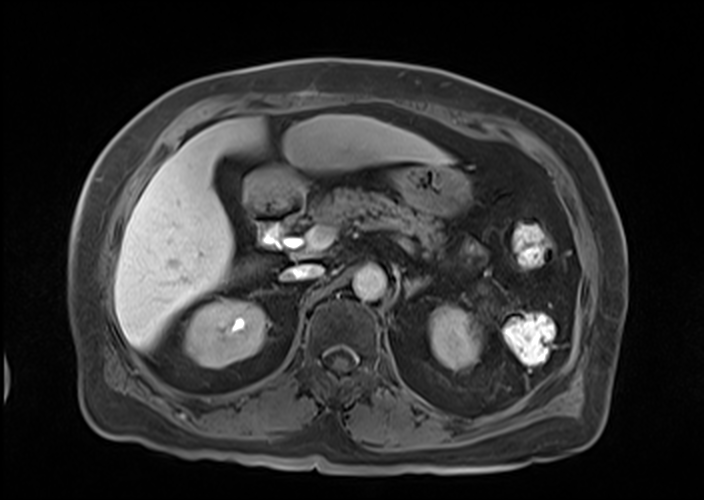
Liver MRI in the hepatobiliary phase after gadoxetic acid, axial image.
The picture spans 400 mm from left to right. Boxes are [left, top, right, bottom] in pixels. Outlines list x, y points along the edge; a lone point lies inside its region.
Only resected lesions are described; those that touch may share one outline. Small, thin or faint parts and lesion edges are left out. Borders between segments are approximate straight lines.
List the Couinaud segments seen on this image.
Segments 3, 4, 5 and 6.
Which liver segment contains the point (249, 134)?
Segment 4.
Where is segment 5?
Outline 208,128 221,150 221,155 213,162 211,185 233,232 233,255 227,269 118,271 118,256 128,220 148,184 188,140.